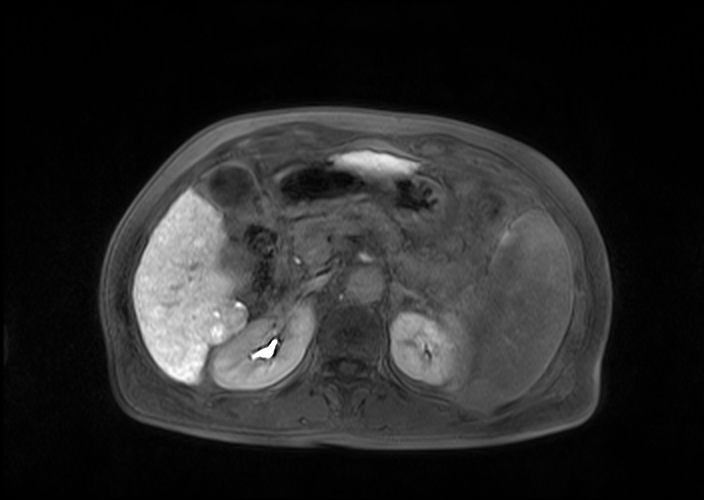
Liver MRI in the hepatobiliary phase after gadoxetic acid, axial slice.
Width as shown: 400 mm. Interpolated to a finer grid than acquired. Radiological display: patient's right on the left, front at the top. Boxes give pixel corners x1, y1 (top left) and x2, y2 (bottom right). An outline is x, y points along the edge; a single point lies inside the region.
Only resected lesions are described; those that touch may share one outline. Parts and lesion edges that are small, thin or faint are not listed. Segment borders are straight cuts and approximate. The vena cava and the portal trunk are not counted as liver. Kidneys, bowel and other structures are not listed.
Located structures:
- Liver: x1=134 y1=188 x2=255 y2=381 and x1=336 y1=152 x2=417 y2=175
- Spleen: x1=458 y1=210 x2=573 y2=405
- Right back muscle group (paraspinal): (285, 412)
- Left back muscle group (paraspinal): (400, 416)
- Focal liver lesion: x1=214 y1=242 x2=255 y2=275; located in segment V; 24 mm across on this slice; hypointense relative to the liver